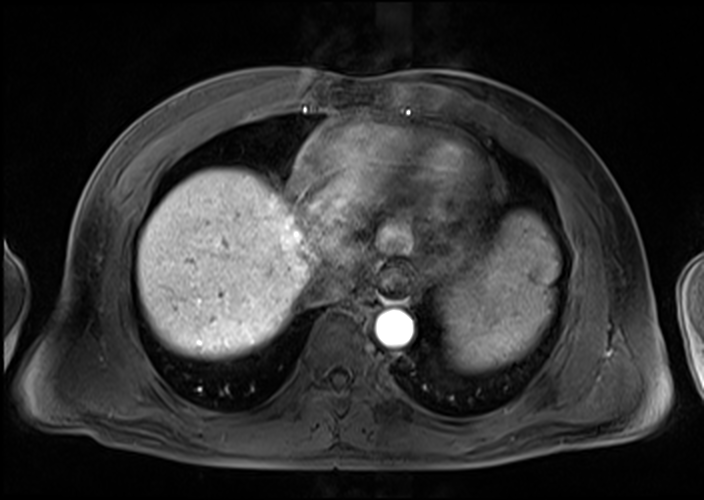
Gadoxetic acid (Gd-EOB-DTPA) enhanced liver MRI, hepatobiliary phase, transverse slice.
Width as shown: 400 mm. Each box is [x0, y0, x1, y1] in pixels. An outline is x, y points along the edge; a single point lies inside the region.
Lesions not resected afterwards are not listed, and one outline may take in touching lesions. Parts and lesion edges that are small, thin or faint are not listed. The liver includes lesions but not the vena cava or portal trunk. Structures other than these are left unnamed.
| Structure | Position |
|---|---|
| liver | [138, 170, 305, 355] |
This slice passes through no resected lesion.